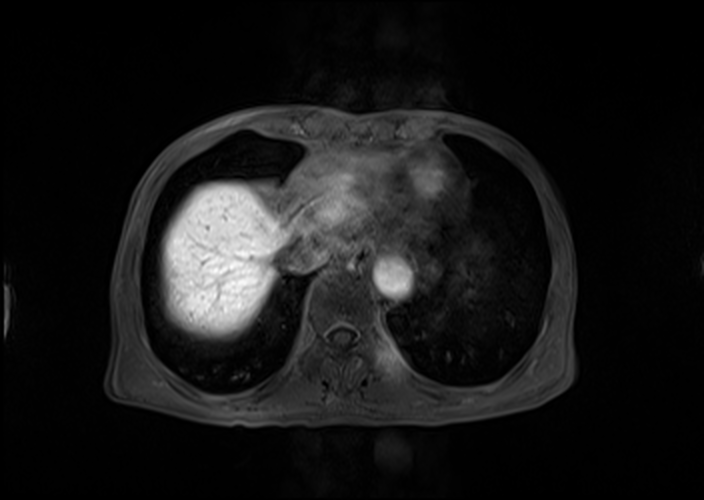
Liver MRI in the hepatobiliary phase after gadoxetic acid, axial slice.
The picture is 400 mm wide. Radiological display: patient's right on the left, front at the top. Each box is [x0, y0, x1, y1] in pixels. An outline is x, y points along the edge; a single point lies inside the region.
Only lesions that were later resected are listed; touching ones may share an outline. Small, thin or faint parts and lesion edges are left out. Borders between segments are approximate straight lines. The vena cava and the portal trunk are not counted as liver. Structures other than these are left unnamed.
The liver is seen at outline 222,180 247,184 279,224 271,252 271,269 275,273 257,311 243,327 227,335 202,335 172,315 166,299 164,248 170,226 184,202 200,186.